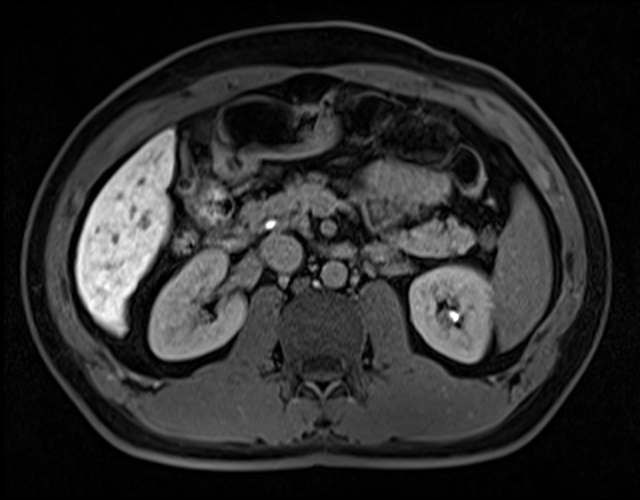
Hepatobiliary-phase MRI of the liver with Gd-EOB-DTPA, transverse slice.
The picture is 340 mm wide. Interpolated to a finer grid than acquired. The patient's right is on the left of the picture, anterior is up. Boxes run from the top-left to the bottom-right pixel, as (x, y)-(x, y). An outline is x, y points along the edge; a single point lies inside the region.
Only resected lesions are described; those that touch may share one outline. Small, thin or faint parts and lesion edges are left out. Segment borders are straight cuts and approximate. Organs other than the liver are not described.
S5 is seen at (84, 130)-(173, 233). S6 lies at (76, 230)-(161, 331).
No resected lesion lies on this slice.